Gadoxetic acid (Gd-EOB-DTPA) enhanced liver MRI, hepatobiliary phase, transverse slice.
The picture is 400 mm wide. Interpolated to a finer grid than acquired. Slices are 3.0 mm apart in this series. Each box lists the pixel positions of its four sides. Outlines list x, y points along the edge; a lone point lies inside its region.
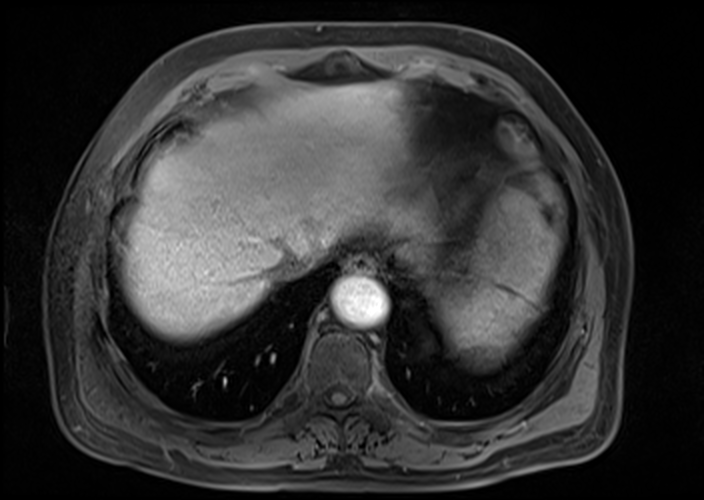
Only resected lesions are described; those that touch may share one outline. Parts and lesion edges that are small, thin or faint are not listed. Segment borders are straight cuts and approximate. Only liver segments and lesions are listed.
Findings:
- Segment II: outline (356, 84) (389, 84) (395, 90) (407, 149) (413, 163) (427, 178) (437, 204) (437, 245) (427, 265) (400, 263) (396, 257) (400, 238) (391, 227) (381, 223) (370, 223) (342, 233) (329, 243) (314, 243) (266, 104) (304, 90)
- Segment IV: outline (264, 106) (313, 236) (313, 243) (301, 251) (280, 245) (174, 151) (195, 142) (210, 126) (257, 112)
- Segment VII: outline (262, 280) (263, 291) (249, 307) (227, 321) (193, 335) (166, 333) (142, 315)
- Segment VIII: outline (170, 150) (285, 249) (281, 257) (261, 274) (261, 281) (140, 313) (124, 287) (126, 234) (134, 212) (142, 203) (142, 188) (150, 166)